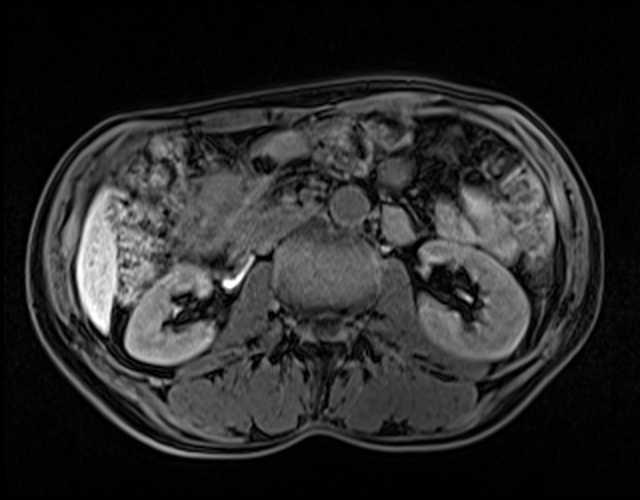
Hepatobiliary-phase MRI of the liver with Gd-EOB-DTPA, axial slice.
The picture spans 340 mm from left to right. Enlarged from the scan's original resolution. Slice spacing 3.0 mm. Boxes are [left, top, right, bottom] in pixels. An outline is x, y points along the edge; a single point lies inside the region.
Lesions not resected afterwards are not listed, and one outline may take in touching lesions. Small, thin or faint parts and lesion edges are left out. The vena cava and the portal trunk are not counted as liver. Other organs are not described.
{"liver": "[78, 188, 115, 333]", "right paraspinal muscle group (erector spinae)": "[168, 364, 309, 435]", "left paraspinal muscle group (erector spinae)": "[332, 360, 477, 429]"}